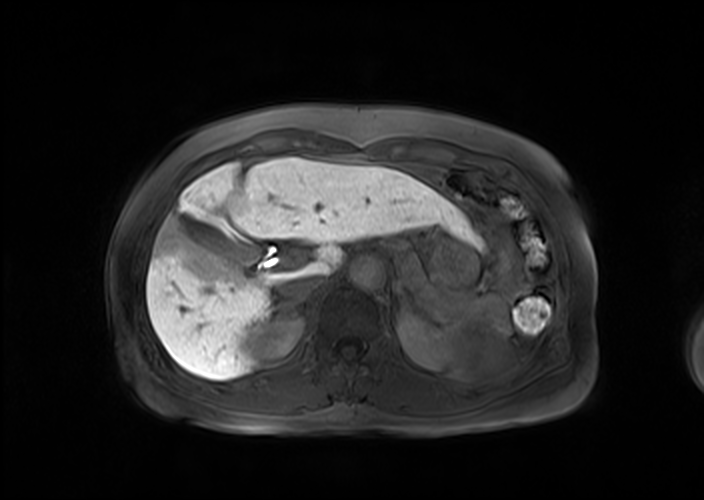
Gd-EOB-DTPA MRI, hepatobiliary phase, before liver resection, transverse slice.
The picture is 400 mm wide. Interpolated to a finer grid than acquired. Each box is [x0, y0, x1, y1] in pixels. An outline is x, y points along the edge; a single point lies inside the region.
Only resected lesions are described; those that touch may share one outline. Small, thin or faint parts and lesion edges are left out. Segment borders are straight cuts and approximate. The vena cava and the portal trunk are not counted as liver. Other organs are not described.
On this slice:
- Liver: box [146, 218, 267, 379] and point (215, 188) and outline 282,158 336,166 385,166 397,170 455,204 471,229 483,240 483,247 478,249 441,223 416,225 332,243 341,252 337,265 323,275 300,275 298,272 313,262 318,257 318,250 329,243 316,243 305,237 258,237 242,231 232,221 232,210 244,191 246,172 258,164
- Spleen: [462, 332, 513, 379]
No lesion that was later resected is cut by this slice.